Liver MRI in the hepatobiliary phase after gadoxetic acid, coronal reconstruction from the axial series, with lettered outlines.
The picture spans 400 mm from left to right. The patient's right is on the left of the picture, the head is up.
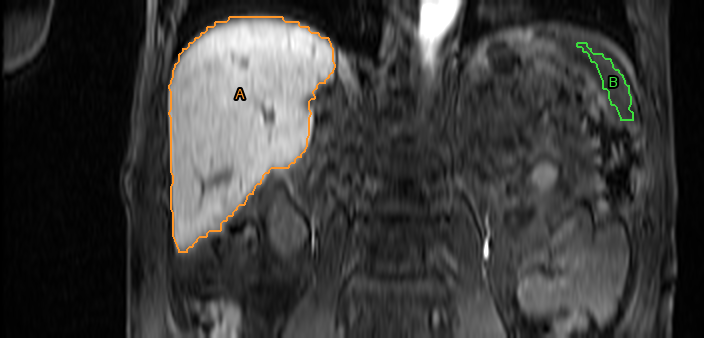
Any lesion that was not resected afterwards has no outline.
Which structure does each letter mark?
A: liver
B: spleen